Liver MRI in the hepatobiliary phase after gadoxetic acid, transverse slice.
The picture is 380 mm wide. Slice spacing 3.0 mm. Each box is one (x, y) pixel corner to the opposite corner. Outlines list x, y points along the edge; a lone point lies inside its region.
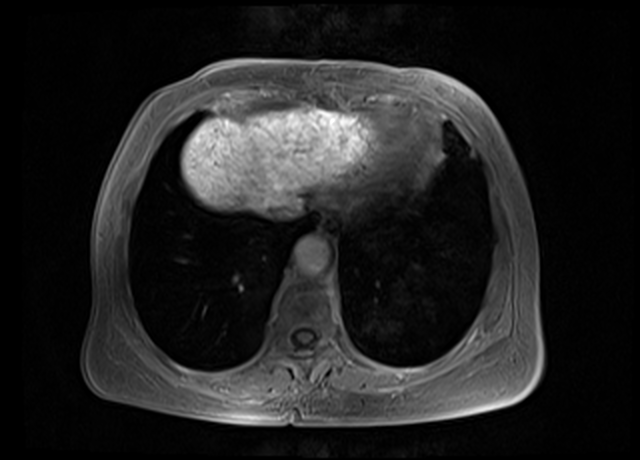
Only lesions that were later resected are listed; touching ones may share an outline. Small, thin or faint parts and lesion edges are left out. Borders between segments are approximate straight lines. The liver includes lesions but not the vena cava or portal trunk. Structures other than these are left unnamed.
The liver occupies outline 294,110 323,110 365,122 373,134 371,165 364,167 353,179 310,185 281,203 261,207 218,209 204,203 192,191 184,177 182,158 188,140 204,122 229,120 245,124 254,118.